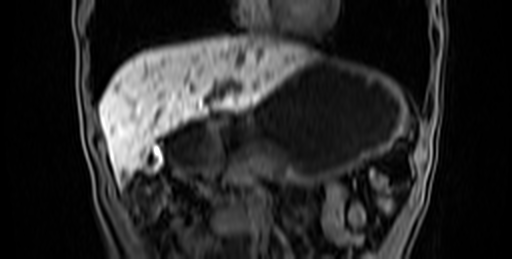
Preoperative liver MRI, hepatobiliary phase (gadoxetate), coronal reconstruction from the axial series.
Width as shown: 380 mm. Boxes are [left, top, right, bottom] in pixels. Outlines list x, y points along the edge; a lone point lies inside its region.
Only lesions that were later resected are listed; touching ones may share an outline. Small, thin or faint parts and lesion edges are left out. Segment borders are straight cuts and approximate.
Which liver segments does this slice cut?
S2, S3, S4, S5 and S8.
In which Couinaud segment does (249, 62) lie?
S2.
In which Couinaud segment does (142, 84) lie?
S8.
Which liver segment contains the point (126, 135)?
S5.